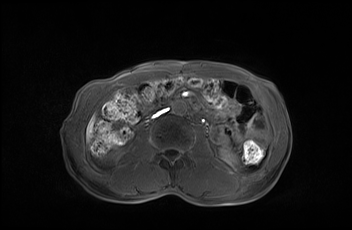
Preoperative liver MRI, hepatobiliary phase (gadoxetate), axial slice.
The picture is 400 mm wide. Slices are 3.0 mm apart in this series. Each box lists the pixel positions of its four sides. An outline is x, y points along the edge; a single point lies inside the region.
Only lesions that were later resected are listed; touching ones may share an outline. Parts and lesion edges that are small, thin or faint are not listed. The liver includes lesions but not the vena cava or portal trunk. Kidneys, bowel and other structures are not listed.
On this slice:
- Liver: left=86, top=114, right=94, bottom=143
- Right back muscle group (paraspinal): (127, 181)
- Left back muscle group (paraspinal): left=178, top=167, right=236, bottom=195
No resected lesion lies on this slice.